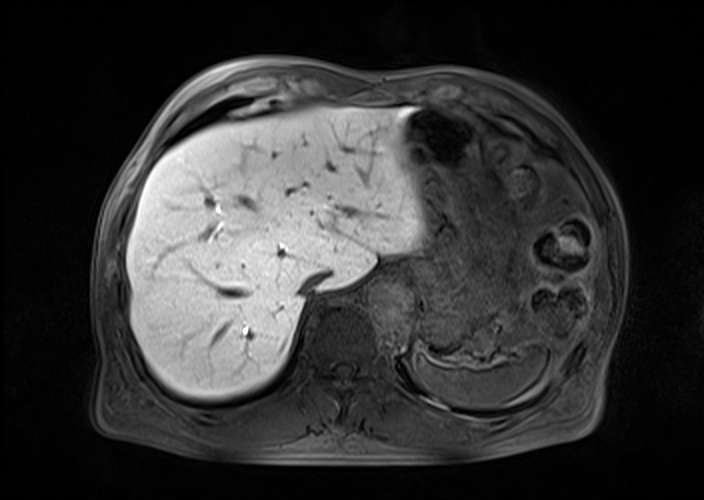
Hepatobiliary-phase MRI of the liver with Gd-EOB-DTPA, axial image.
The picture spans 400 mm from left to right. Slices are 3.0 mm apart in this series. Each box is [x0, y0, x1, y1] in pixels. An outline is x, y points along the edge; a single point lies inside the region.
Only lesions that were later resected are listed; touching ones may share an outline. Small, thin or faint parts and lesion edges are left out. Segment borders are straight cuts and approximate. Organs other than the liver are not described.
Segment I (caudate lobe) lies at outline 332,240 349,242 367,250 377,258 377,263 365,275 345,287 316,293 316,286 334,275 333,271 316,273 316,254. Segment II (left lateral section, superior) lies at outline 322,108 413,108 411,115 401,122 397,145 415,174 423,204 425,231 417,249 409,253 376,253 374,257 367,249 349,241 330,241 326,223 326,158 318,115. Segment IV (left medial section): outline 290,110 317,110 321,126 325,158 325,223 329,241 317,253 182,143 218,122 271,118. Segment VII (right posterior section, superior): outline 300,288 305,301 281,371 265,385 233,397 196,399 162,383 150,371 140,340 130,327 130,290. Segment VIII (right anterior section, superior) is seen at outline 178,144 189,148 315,254 315,273 299,289 130,289 126,248 142,186 158,158.
This slice passes through no resected lesion.